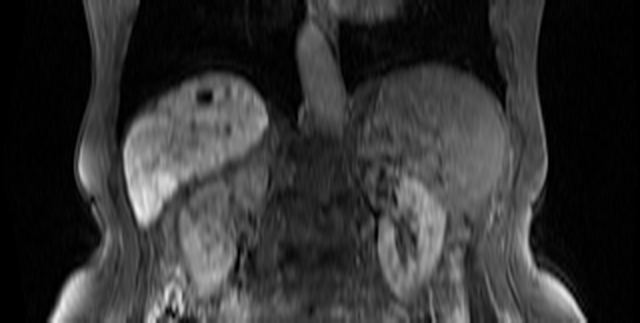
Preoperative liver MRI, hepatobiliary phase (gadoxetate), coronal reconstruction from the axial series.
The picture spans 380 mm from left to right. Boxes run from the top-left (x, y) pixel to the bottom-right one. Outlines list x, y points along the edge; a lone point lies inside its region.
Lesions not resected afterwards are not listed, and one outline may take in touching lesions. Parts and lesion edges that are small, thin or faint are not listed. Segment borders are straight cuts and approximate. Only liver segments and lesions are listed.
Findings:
- S6: (124, 116) to (267, 221)
- S7: (144, 76) to (265, 115)